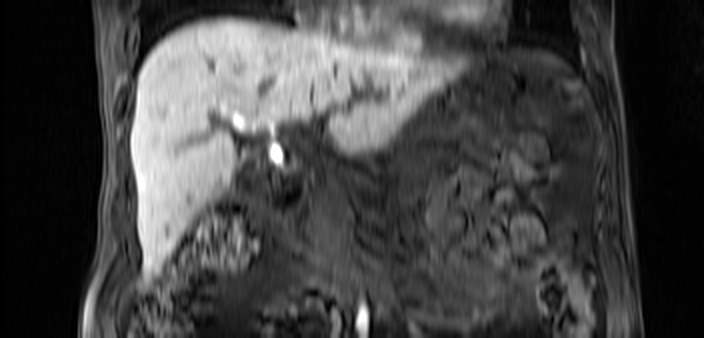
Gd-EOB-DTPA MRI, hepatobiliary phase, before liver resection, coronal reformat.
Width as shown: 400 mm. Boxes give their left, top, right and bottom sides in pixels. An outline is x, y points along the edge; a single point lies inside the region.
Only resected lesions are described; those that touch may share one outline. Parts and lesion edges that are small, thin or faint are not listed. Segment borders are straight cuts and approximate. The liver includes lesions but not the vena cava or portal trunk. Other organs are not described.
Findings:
- Liver: outline (209, 16) (266, 21) (299, 37) (361, 53) (421, 48) (425, 58) (460, 58) (465, 67) (411, 112) (398, 136) (364, 152) (339, 147) (328, 135) (326, 115) (293, 120) (276, 131) (231, 131) (239, 162) (229, 175) (229, 188) (195, 207) (161, 267) (145, 279) (130, 157) (138, 75) (150, 48) (167, 32)
This slice passes through no resected lesion.